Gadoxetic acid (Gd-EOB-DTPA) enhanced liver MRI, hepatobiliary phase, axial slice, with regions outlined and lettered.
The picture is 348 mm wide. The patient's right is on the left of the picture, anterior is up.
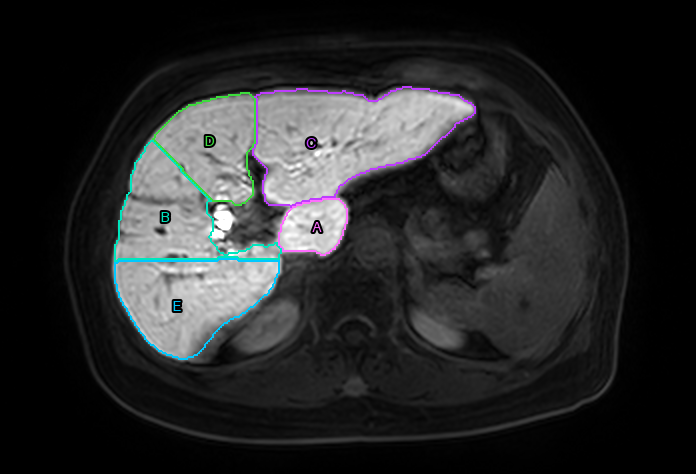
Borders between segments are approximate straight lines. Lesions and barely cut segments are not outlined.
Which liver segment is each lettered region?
A: S1
B: S5
C: S3
D: S4
E: S6